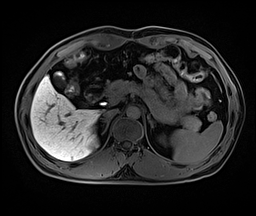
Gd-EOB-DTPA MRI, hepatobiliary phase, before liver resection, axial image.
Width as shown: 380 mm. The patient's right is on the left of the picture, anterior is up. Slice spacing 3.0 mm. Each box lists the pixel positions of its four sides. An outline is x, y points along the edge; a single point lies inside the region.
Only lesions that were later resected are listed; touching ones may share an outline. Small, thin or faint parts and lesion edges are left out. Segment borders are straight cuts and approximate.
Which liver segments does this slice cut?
Segments V and VI.
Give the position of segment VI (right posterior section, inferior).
Outline (90, 121) (95, 121) (92, 125) (92, 131) (95, 135) (95, 137) (98, 139) (98, 147) (93, 149) (85, 156) (74, 160) (64, 160) (50, 154) (38, 143) (33, 133) (35, 131).
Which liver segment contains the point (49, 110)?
Segment V (right anterior section, inferior).
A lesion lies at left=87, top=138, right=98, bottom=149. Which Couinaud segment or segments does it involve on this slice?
Segment VI.